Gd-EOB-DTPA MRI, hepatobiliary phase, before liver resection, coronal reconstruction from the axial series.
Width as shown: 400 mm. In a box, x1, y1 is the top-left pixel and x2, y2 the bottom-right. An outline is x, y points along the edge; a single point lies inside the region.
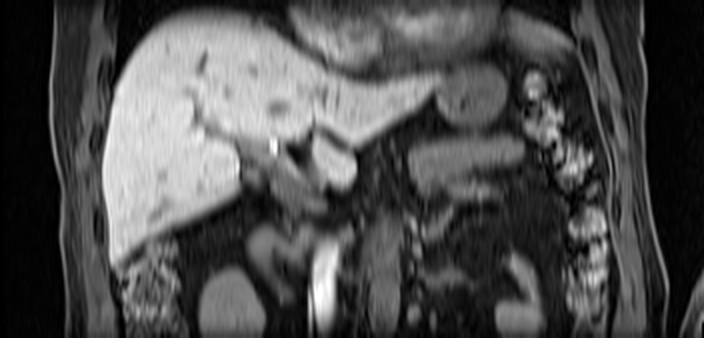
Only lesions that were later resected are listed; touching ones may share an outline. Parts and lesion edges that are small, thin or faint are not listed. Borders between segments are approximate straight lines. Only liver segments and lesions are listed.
S1 occupies outline 315,132 323,132 329,143 335,143 337,148 347,148 353,154 357,178 350,189 333,189 330,184 321,184 314,178 318,170 312,162 310,143. S2 lies at outline 403,74 442,74 443,77 427,91 416,110 395,120 392,126 385,126 378,136 341,137 332,131 316,131 320,107 330,88 329,79 348,79 351,85 386,85 389,79 400,79. S4 is seen at outline 269,31 290,42 303,58 312,58 325,74 339,75 327,80 329,88 319,107 315,131 302,142 279,142 272,135 268,122 276,109 274,101 248,77 248,48 259,32. S5 occupies outline 105,142 235,143 239,188 227,196 228,205 217,205 200,221 169,226 154,237 145,237 124,263 111,268 108,212 102,194. S8 is seen at outline 178,11 247,11 253,21 269,27 257,33 245,61 249,83 273,101 275,109 267,125 276,142 106,141 114,85 124,72 124,64 151,32.